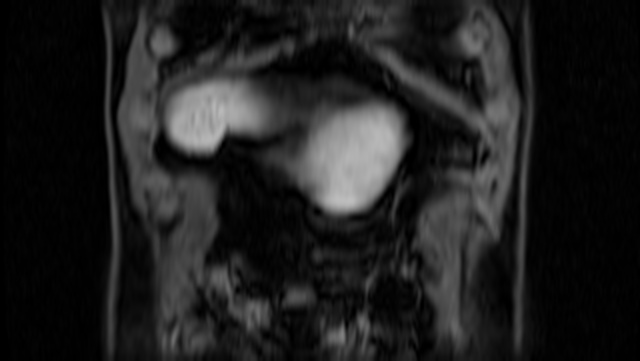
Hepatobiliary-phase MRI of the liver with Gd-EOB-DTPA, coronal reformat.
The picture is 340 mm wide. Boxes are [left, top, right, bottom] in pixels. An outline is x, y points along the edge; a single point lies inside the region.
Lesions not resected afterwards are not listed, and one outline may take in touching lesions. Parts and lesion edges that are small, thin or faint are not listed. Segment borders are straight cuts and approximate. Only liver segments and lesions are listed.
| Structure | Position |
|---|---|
| segment 3 | (352, 155) |
| segment 4 | (199, 117) |